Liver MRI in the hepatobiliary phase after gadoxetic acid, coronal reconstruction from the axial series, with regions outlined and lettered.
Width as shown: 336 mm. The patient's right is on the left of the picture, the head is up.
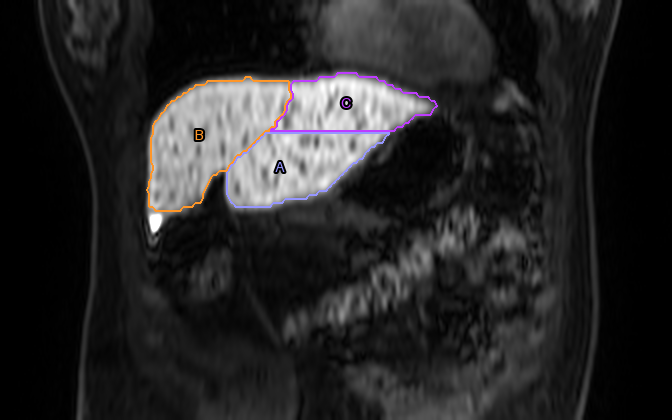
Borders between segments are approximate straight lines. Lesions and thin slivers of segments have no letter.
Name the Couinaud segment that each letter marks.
A: segment III
B: segment IV
C: segment II